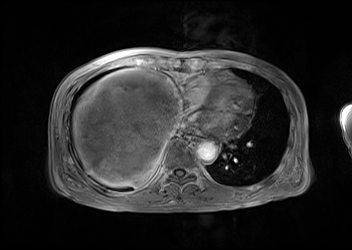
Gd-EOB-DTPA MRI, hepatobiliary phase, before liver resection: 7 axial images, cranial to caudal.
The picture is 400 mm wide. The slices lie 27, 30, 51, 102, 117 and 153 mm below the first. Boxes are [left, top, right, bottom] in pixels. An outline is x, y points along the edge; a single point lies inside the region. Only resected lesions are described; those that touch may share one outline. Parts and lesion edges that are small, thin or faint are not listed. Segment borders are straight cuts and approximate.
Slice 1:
Cuts segments IV, VII and VIII. Focal liver lesion at [77, 69, 178, 181], located in segment VIII, partly also segment VII, measuring 134 mm on this slice, hypointense relative to the liver.
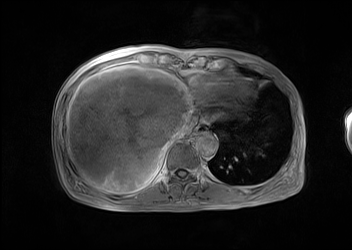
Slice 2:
Cuts segments IV, VII and VIII. Focal liver lesion at [70, 66, 188, 192], located in segment VIII, partly also segments VII and IV, measuring 154 mm on this slice.
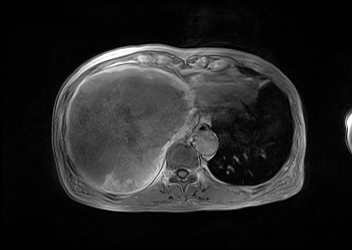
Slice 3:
Cuts segments IV, VII and VIII. Focal liver lesion at [67, 68, 189, 191], in segment VIII, partly also segments VII and IV, measuring 153 mm on this slice, darker than the surrounding parenchyma.
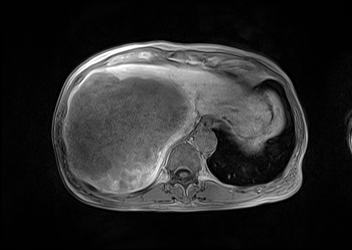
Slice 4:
Cuts segments II, IV, VII and VIII. Focal liver lesion at [66, 71, 189, 189], lying in segments IV, VII and VIII, 147 mm across on this slice, hypointense relative to the liver.
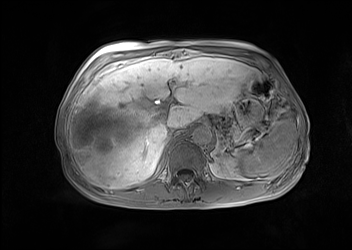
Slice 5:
Cuts segments I, III, IV, VII and VIII. Focal liver lesion at [72, 87, 139, 179], located in segment VIII with extension into segment VII, 106 mm across on this slice, hypointense relative to the liver.
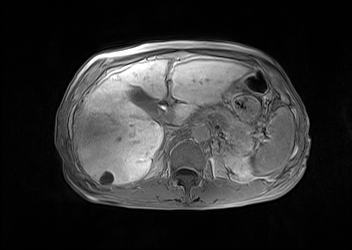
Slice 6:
Cuts segments I, III, IV, V and VI. Focal liver lesion at [76, 112, 119, 144], located in segment V, longest diameter 51 mm here, hypointense to the surrounding liver.
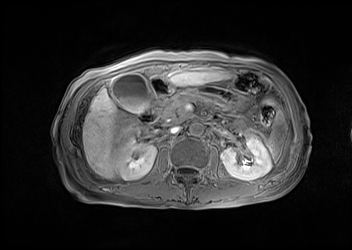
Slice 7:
Cuts segments III, V and VI.
Summary: focal liver lesion in segment VIII, extending into segment VII, up to 154 mm across; later resected.